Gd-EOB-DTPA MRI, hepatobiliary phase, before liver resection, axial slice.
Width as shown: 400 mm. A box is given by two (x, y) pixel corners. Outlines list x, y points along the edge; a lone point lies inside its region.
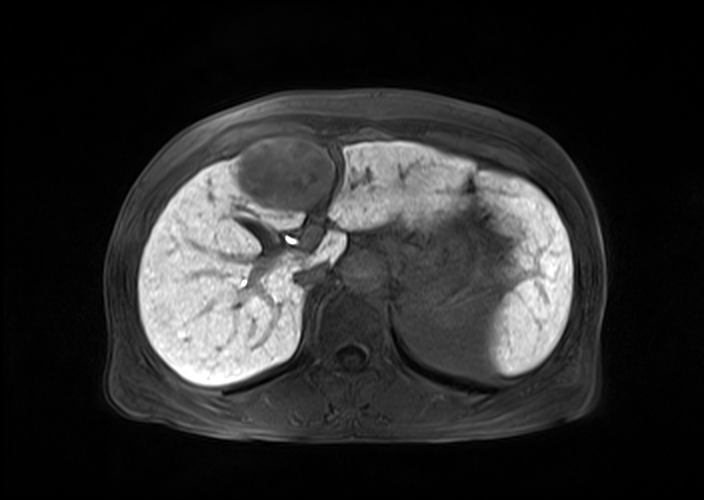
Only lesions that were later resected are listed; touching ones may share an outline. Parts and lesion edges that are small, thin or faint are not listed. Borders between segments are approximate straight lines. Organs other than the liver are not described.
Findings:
- Segment I: outline (330, 230) (341, 230) (347, 238) (343, 253) (335, 261) (320, 261) (307, 269) (292, 271) (280, 257) (280, 252) (299, 252) (304, 256) (311, 256)
- Segment III: outline (364, 142) (465, 156) (547, 196) (573, 275) (567, 323) (543, 361) (506, 375) (490, 359) (494, 314) (530, 278) (514, 257) (518, 236) (473, 173) (455, 207) (431, 219) (392, 215) (346, 229) (330, 217) (344, 148)
- Segment IV: outline (276, 136) (295, 136) (317, 142) (331, 152) (337, 164) (335, 185) (311, 206) (303, 221) (293, 229) (272, 227) (210, 167) (231, 160) (258, 140)
- Segment V: outline (206, 168) (211, 168) (267, 222) (253, 213) (233, 214) (233, 219) (263, 246) (268, 256) (279, 256) (287, 267) (140, 275) (142, 256) (158, 218) (180, 188)
- Segment VI: (140, 268)-(303, 385)
- Liver lesion: (232, 136)-(337, 213); lying in segment IV; measuring 61 mm on this slice; darker than the surrounding parenchyma